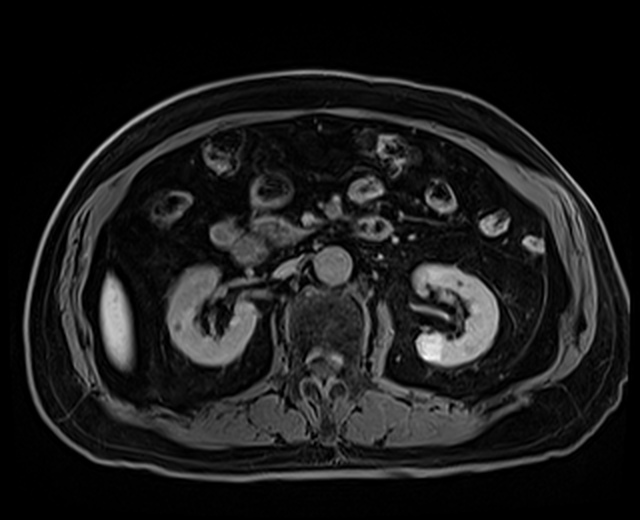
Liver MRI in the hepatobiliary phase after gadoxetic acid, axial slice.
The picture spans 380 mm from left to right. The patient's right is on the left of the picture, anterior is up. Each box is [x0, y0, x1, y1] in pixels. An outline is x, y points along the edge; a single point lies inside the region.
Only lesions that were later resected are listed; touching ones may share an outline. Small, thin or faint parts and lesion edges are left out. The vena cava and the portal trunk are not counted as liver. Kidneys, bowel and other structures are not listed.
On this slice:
- Liver: [100, 276, 133, 371]
- Right back muscle group (paraspinal): [182, 396, 317, 443]
- Left back muscle group (paraspinal): [332, 390, 481, 445]
No resected lesion lies on this slice.